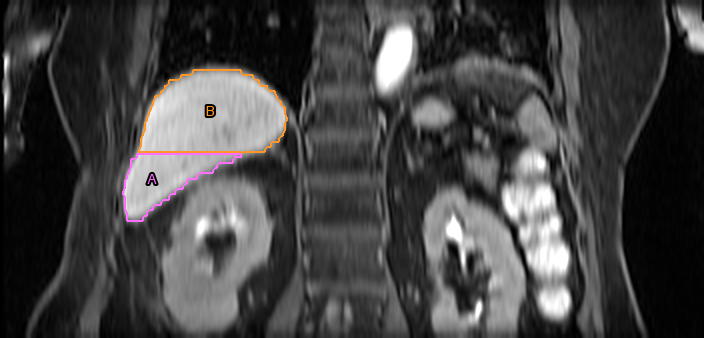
Hepatobiliary-phase MRI of the liver with Gd-EOB-DTPA, coronal reformatted image, with regions outlined and lettered.
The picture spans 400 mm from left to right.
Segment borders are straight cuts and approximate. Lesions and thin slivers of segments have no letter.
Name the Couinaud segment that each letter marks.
A: segment 6
B: segment 7